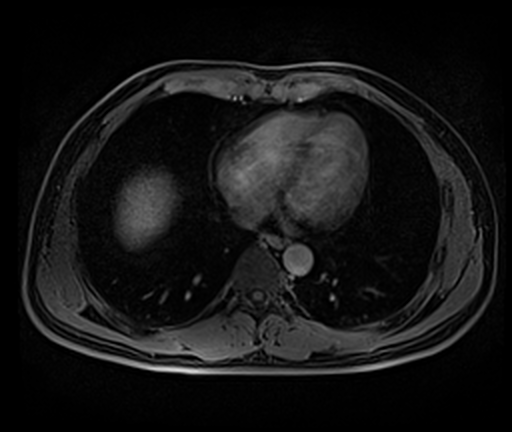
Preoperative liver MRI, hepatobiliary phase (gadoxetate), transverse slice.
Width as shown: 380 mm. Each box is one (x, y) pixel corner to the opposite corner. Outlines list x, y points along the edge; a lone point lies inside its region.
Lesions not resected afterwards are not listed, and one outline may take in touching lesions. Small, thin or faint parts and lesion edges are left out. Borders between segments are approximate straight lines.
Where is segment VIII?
(120, 182) to (171, 243).
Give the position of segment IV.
Outline 142,176 163,176 171,188 171,197 168,197 167,195 164,195 163,193 160,193 159,191 136,181.
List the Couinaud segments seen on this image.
Segments IV and VIII.
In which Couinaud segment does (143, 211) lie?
Segment VIII.